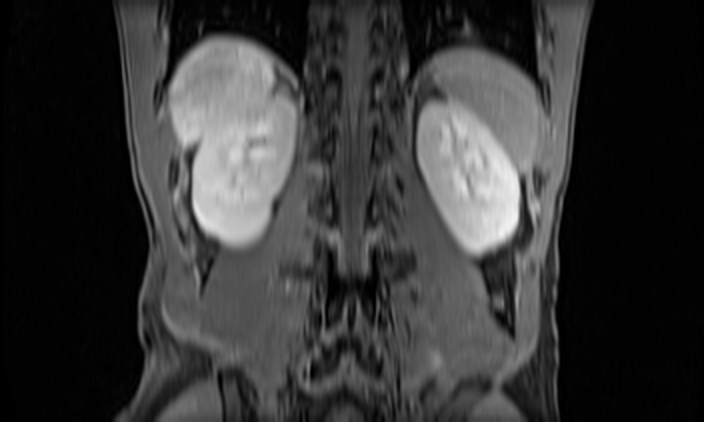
Gadoxetic acid (Gd-EOB-DTPA) enhanced liver MRI, hepatobiliary phase, coronal reconstruction from the axial series.
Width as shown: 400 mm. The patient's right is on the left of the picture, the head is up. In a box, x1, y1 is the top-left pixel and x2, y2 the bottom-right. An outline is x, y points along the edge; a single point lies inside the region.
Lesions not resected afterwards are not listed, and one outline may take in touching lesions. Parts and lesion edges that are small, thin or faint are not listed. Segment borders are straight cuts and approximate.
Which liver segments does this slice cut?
Segments VI and VII.
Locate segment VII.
Outline 203,42 248,42 269,59 269,67 273,69 271,83 261,104 246,115 211,120 208,126 171,126 174,101 170,85 178,77 180,64.
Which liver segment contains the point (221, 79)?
Segment VII.